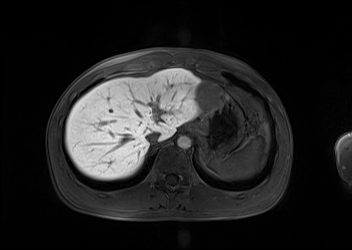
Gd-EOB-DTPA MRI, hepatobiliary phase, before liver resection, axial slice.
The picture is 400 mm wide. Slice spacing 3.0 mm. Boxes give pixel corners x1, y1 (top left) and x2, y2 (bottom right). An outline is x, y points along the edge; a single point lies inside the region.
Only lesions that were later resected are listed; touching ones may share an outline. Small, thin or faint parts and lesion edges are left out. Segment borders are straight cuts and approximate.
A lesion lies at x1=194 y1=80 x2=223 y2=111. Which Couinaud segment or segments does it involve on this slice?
Segment 2.
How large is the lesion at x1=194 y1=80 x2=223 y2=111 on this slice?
About 37 mm.
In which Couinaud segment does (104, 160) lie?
Segment 7.
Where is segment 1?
x1=152 y1=121 x2=176 y2=142.
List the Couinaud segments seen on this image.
Segments 1, 2, 4, 7 and 8.
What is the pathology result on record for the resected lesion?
Hepatocellular carcinoma.